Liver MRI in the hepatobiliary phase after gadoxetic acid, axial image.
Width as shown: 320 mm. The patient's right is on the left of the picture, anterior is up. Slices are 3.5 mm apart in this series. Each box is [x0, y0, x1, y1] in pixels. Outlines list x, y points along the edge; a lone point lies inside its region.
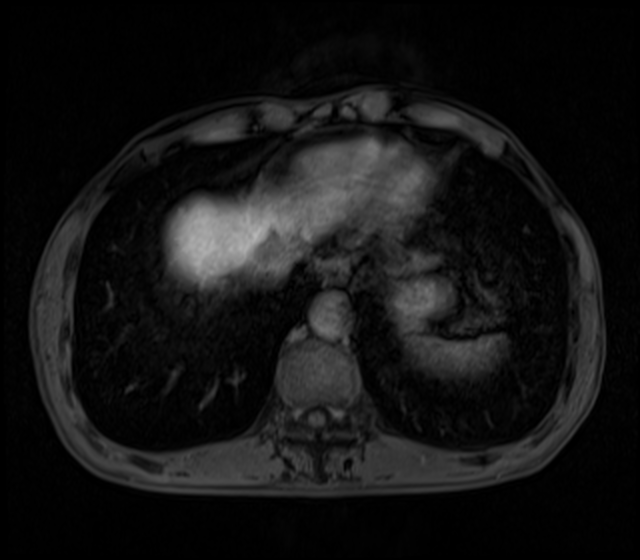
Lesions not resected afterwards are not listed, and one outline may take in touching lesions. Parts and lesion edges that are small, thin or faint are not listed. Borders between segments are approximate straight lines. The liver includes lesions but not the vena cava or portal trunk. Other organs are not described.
Liver: [172, 198, 337, 279]. The spleen lies at [406, 336, 505, 371].
No resected lesion lies on this slice.